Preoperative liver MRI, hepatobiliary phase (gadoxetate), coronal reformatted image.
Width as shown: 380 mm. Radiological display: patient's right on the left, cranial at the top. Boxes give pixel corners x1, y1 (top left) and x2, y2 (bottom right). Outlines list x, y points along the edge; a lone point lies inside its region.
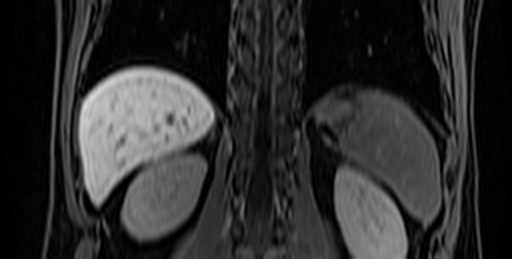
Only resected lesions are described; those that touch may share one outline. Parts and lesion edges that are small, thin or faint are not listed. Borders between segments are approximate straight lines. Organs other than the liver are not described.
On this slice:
- Couinaud segment VI: outline 80,121 210,121 211,124 202,137 186,145 184,149 135,165 111,187 103,201 96,205 86,189 84,180
- Couinaud segment VII: outline 138,65 147,65 149,69 165,69 167,73 176,73 185,81 190,81 207,98 213,110 213,120 80,120 82,106 88,94 101,81 113,73 120,73 122,69 136,69
No lesion that was later resected is cut by this slice.